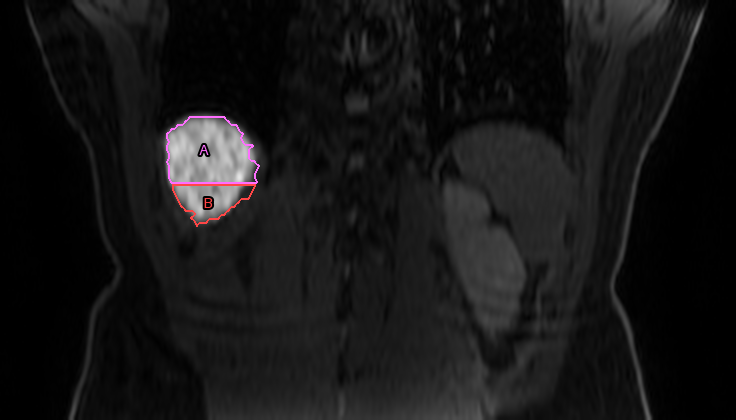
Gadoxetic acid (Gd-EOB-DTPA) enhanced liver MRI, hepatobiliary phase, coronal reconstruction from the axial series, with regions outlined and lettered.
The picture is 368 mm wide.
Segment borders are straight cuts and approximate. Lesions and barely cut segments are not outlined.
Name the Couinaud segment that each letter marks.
A: segment VII (right posterior section, superior)
B: segment VI (right posterior section, inferior)